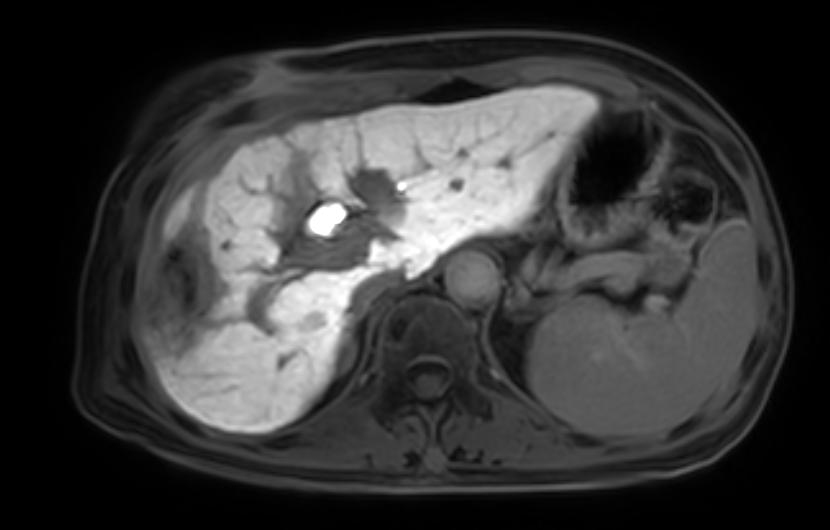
Preoperative liver MRI, hepatobiliary phase (gadoxetate), axial image.
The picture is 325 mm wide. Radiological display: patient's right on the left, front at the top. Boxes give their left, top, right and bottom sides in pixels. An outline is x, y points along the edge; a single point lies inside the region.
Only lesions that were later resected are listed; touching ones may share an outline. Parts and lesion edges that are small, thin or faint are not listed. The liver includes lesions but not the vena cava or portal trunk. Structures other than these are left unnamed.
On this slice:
- Liver: outline (548, 86) (583, 91) (595, 107) (527, 212) (454, 243) (418, 275) (394, 269) (359, 281) (327, 378) (293, 418) (263, 431) (227, 429) (171, 396) (157, 368) (169, 340) (148, 326) (143, 289) (156, 247) (178, 233) (166, 230) (172, 210) (202, 179) (207, 184) (243, 147) (303, 124)
- Spleen: left=533, top=221, right=756, bottom=433
- Liver lesion 1: outline (202, 179) (206, 180) (209, 252) (231, 292) (213, 301) (196, 337) (182, 355) (175, 356) (165, 333) (147, 324) (143, 289) (156, 247) (163, 239) (176, 237); measuring 70 mm on this slice; hypointense relative to the liver
- Liver lesion 2: left=306, top=310, right=326, bottom=329; measuring 9 mm on this slice